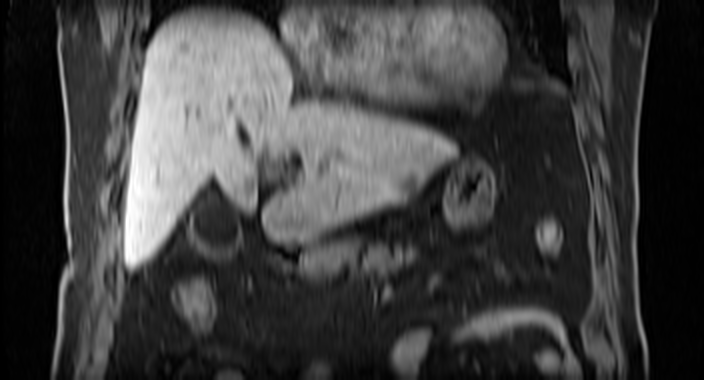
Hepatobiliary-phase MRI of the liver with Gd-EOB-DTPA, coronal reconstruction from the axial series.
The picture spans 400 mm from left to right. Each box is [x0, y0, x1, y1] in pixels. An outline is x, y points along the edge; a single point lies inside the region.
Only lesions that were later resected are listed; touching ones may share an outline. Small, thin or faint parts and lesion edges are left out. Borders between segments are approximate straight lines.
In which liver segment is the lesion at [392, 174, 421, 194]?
Segment II with extension into segment III.
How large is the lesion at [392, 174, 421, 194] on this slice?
About 16 mm.
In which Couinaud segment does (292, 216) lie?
Segment III (left lateral section, inferior).
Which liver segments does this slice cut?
Segments II, III, IV, V and VIII.
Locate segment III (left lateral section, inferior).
Outline 279,190 419,193 406,205 385,205 371,215 361,215 358,221 337,226 318,242 279,247 260,230 260,212.